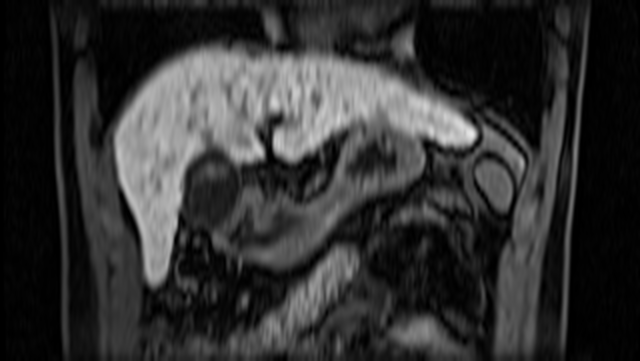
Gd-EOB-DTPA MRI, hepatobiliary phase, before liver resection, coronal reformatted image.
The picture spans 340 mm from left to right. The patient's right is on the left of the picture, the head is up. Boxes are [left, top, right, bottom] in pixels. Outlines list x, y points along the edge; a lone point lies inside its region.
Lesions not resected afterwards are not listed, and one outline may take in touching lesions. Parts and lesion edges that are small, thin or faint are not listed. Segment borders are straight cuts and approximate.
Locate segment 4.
Outline 197,45 230,45 233,51 244,51 247,56 297,57 291,100 284,112 269,112 259,125 257,139 263,156 255,157 252,163 235,163 220,146 203,146 194,157 188,119 190,51.
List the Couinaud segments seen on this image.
Segments 2, 3, 4, 5 and 8.
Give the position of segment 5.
Outline 117,129 191,131 193,157 183,170 183,190 169,263 160,281 149,281 144,269 140,227 120,184 114,145.
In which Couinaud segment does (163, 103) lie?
Segment 8.